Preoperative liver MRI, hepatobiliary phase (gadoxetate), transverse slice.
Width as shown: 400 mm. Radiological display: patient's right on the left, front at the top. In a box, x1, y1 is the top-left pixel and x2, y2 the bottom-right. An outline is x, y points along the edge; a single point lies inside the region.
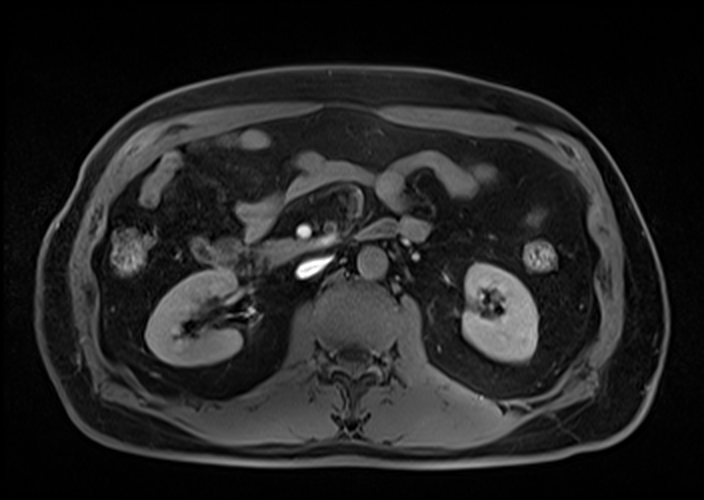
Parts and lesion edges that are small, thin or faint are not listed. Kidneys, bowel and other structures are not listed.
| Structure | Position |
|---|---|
| right paraspinal muscle group | x1=196 y1=376 x2=341 y2=439 |
| left paraspinal muscle group | x1=358 y1=378 x2=505 y2=441 |